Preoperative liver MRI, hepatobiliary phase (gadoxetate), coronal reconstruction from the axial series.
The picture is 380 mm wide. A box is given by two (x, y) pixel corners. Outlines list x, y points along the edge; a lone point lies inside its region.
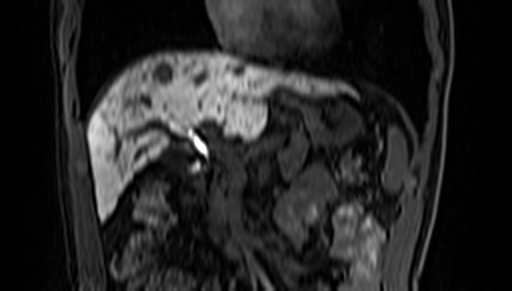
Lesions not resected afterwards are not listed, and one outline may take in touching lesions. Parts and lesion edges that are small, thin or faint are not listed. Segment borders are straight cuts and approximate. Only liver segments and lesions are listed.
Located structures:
- S1: outline (235, 97) (242, 97) (245, 101) (263, 101) (265, 124) (259, 136) (255, 136) (253, 140) (244, 140) (242, 136) (230, 136) (228, 132) (224, 132) (224, 126) (218, 120) (222, 110)
- S2: outline (242, 65) (340, 81) (356, 89) (357, 95) (355, 99) (350, 92) (317, 96) (288, 84) (275, 84) (263, 100) (245, 100) (240, 96)
- S4: outline (204, 53) (219, 53) (221, 57) (233, 57) (239, 65) (239, 96) (235, 96) (221, 110) (217, 120) (214, 116) (204, 120) (202, 116)
- S5: outline (89, 129) (160, 129) (167, 138) (167, 144) (159, 150) (157, 156) (140, 165) (131, 174) (107, 217) (100, 217) (98, 213) (88, 144)
- S8: outline (170, 49) (195, 49) (197, 53) (203, 53) (203, 120) (199, 120) (197, 124) (183, 124) (181, 128) (176, 124) (151, 124) (149, 128) (90, 128) (94, 110) (126, 69) (142, 61) (144, 57) (150, 57) (152, 53) (168, 53)
- Hepatic lesion: outline (158, 61) (165, 61) (167, 65) (171, 65) (171, 79) (168, 84) (161, 84) (154, 79); lying in S8; measuring 19 mm on this slice; darker than the surrounding parenchyma